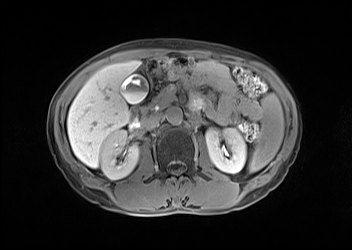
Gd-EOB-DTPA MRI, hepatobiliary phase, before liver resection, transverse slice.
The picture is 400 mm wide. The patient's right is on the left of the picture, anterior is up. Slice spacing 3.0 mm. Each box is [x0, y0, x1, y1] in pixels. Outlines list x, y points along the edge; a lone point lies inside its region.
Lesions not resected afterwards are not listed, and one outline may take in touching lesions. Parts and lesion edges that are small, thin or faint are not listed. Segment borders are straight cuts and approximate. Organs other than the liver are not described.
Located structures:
- S4: (127, 68)
- S5: (98, 106)
- S6: (87, 148)
This slice passes through no resected lesion.